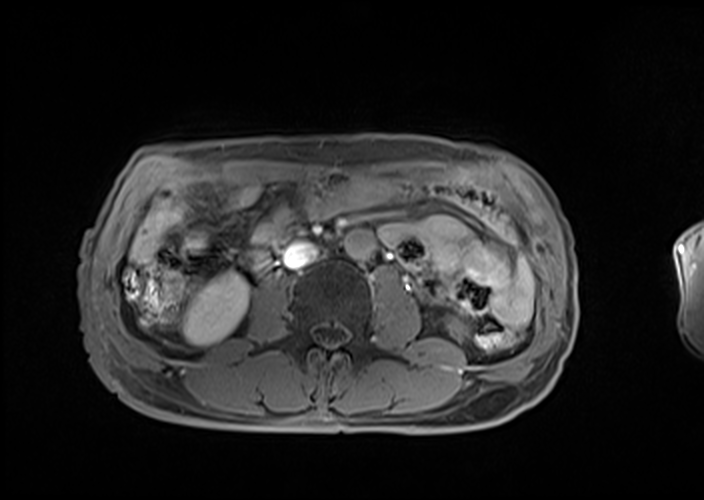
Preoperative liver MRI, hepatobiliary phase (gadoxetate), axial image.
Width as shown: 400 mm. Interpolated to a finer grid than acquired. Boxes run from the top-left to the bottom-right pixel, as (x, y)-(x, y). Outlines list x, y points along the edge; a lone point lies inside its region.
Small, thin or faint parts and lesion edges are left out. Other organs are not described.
{"right paraspinal muscle group (erector spinae)": "outline (260, 354) (283, 358) (288, 364) (309, 364) (315, 368) (315, 383) (305, 394) (303, 407) (295, 411) (268, 411) (258, 401) (255, 404) (257, 413) (236, 413) (210, 405) (190, 393) (188, 378) (194, 372) (212, 366) (235, 366)", "left paraspinal muscle group (erector spinae)": "outline (372, 364) (401, 364) (408, 370) (420, 372) (451, 372) (457, 378) (457, 387) (443, 401) (413, 413) (404, 411) (388, 415) (387, 403) (373, 411) (340, 413) (332, 405) (330, 393) (334, 374) (342, 368) (365, 370)"}